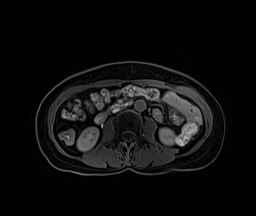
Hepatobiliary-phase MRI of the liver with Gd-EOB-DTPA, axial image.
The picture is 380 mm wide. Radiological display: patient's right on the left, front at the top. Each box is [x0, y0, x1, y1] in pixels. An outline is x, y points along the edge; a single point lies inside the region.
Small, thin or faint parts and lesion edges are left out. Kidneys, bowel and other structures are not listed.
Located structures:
- Right back muscle group (paraspinal): [82, 146, 122, 167]
- Left back muscle group (paraspinal): [133, 148, 174, 167]